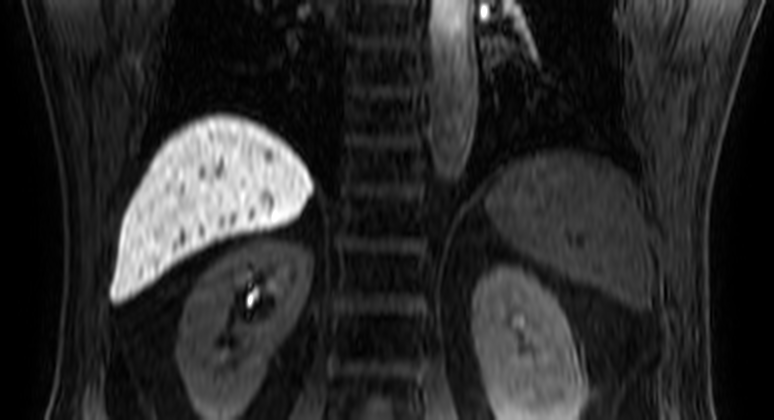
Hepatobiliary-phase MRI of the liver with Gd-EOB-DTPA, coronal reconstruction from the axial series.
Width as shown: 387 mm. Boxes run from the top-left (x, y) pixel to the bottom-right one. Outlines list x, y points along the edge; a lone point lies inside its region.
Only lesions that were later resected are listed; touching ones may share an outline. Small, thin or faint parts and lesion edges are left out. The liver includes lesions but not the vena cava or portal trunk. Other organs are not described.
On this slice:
- Liver: (110, 116) to (311, 299)
- Spleen: (484, 156) to (653, 307)
No lesion that was later resected is cut by this slice.